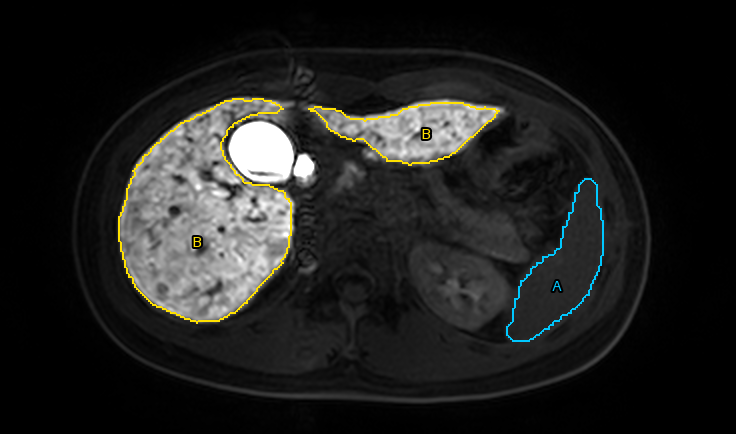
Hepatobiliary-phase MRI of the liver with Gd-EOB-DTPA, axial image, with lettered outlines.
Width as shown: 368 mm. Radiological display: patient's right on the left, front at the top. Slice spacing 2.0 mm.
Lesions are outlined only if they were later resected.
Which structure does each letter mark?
A: spleen
B: liver